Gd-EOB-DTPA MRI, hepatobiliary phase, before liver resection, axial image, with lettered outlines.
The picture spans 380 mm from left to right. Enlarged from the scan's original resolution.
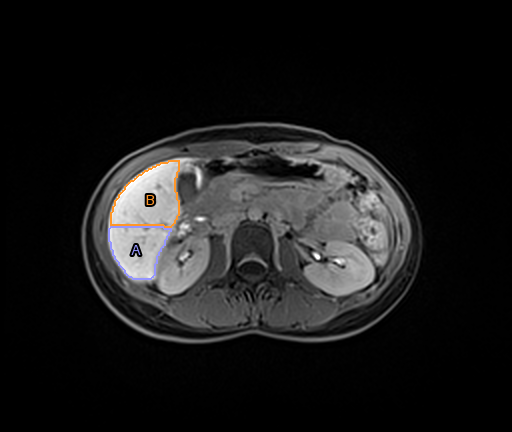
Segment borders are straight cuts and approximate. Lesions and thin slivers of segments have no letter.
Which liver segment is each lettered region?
A: segment VI
B: segment V